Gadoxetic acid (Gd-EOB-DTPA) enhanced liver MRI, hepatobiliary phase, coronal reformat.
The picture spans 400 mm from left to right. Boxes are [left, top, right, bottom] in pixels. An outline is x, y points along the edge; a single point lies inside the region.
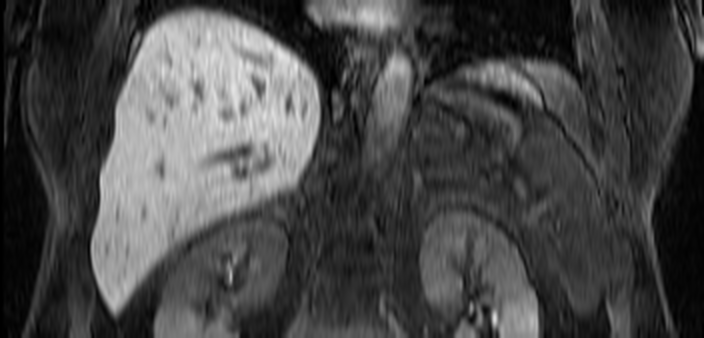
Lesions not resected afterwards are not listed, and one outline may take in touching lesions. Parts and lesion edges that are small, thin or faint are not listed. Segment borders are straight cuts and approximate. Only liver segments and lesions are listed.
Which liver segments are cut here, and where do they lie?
Couinaud segment V is seen at [92, 153, 229, 316]. Couinaud segment VI lies at [214, 153, 311, 216]. Couinaud segment VII occupies outline 181,15 242,21 315,75 319,125 312,153 229,153 224,149 234,138 224,131 172,125 172,112 186,104 176,91 188,77 174,70 192,67 174,40 190,30 172,25. Couinaud segment VIII lies at outline 165,21 189,27 173,38 181,43 181,61 191,67 173,70 187,77 175,91 185,104 171,112 171,125 224,132 233,141 223,152 110,152 114,107 126,75 138,48.
This slice passes through no resected lesion.